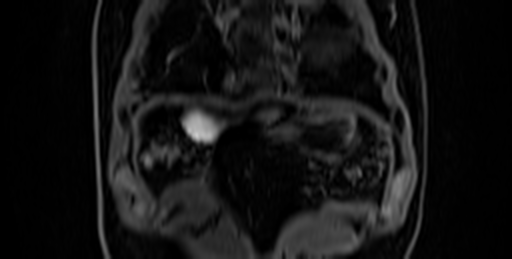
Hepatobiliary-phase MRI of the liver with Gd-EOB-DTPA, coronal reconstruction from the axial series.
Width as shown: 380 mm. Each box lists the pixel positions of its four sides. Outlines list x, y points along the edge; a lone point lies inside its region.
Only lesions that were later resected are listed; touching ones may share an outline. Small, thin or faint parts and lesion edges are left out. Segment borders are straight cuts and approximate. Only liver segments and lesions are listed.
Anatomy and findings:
- Segment III: left=184, top=113, right=219, bottom=141
No lesion that was later resected is cut by this slice.